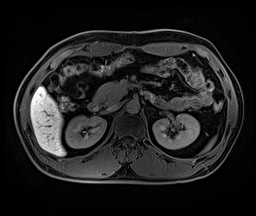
Preoperative liver MRI, hepatobiliary phase (gadoxetate), axial slice.
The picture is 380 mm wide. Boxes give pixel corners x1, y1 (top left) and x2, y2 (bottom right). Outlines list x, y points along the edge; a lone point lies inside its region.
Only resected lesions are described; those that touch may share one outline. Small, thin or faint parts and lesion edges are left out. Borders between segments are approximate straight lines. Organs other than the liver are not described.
Segment 5 lies at (45, 117). Segment 6: (50, 140).
This slice passes through no resected lesion.